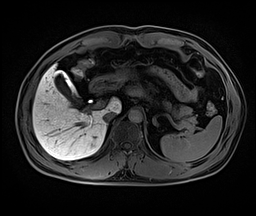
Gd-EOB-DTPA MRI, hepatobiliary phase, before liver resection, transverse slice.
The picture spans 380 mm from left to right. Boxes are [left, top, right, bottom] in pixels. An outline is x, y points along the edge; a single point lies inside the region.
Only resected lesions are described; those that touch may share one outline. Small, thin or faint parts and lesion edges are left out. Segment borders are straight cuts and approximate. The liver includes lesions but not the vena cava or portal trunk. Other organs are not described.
The liver occupies outline 54,65 54,75 52,77 56,89 69,102 70,106 80,113 90,115 94,111 101,111 112,98 118,99 121,104 118,113 110,111 102,116 105,123 104,137 100,146 89,155 74,159 55,157 42,146 36,136 33,125 33,105 36,91 44,74. The spleen is seen at outline 217,116 219,116 221,119 219,133 211,146 200,156 192,159 181,160 170,158 165,155 162,151 162,137 168,135 176,138 184,138 190,135 197,134 203,131 210,123 211,120. The hepatic lesion is seen at [91, 143, 95, 148], in segment VI, longest diameter 10 mm here.